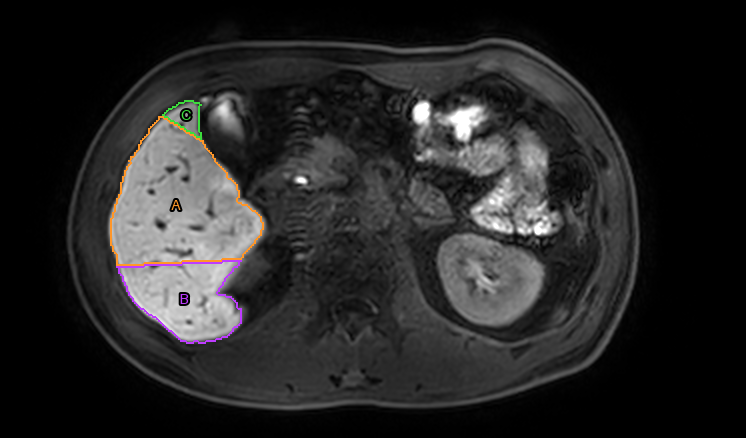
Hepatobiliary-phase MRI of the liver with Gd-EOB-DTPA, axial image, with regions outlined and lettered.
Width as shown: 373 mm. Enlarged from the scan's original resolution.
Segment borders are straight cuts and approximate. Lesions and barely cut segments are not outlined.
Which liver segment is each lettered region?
A: Couinaud segment V
B: Couinaud segment VI
C: Couinaud segment IV